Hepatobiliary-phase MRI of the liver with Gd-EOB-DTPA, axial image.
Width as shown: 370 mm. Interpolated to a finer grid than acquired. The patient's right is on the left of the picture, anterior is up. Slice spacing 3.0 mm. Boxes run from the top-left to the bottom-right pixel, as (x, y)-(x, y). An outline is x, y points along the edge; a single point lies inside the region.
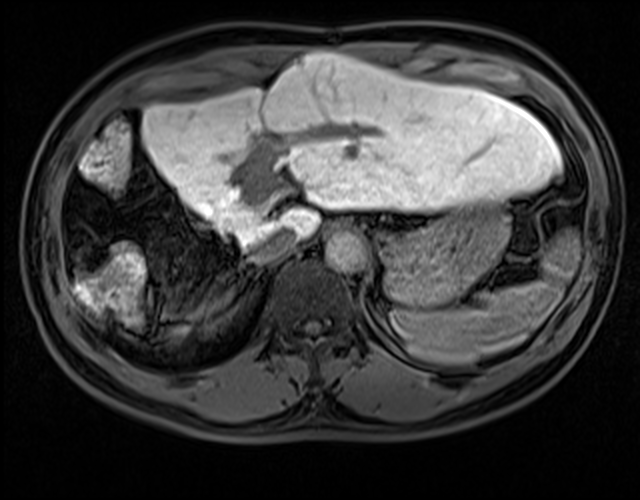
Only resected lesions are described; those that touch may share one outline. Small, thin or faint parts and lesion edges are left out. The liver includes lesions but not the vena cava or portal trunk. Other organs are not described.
{"liver": "(144, 54)-(559, 243)", "spleen": "outline (532, 284) (557, 284) (561, 295) (547, 311) (513, 337) (471, 351) (428, 347) (410, 341) (388, 313) (390, 310) (414, 314) (487, 312) (492, 309) (496, 296) (519, 292) (520, 288) and box (546, 236)-(575, 273)"}
No resected lesion lies on this slice.